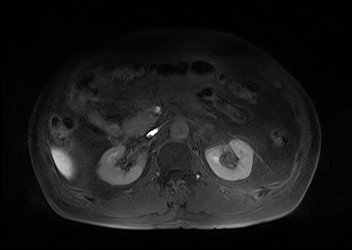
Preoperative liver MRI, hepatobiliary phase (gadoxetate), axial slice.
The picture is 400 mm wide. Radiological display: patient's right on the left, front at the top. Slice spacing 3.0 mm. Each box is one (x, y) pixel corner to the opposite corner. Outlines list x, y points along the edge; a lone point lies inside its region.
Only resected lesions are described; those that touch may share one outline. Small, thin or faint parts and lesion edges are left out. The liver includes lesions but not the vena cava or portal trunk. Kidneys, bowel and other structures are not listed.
The liver lies at outline 51,147 54,147 63,151 70,158 74,169 74,174 71,178 65,177 59,170 51,152. The right paraspinal muscle group (erector spinae) is seen at (145, 201). Left paraspinal muscle group (erector spinae): outline 197,185 215,187 222,194 244,194 253,200 253,206 241,213 228,215 205,214 201,209 198,213 190,212 185,210 185,204 179,200 179,190 185,189 190,196 193,196.
No lesion that was later resected is cut by this slice.